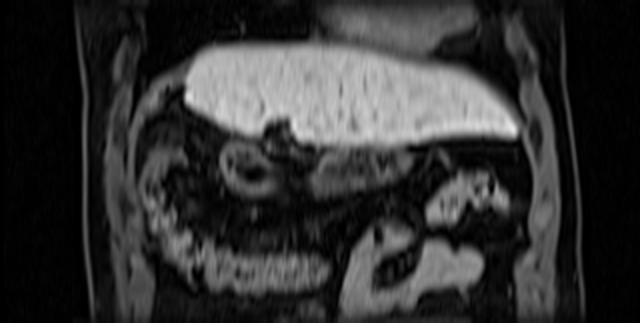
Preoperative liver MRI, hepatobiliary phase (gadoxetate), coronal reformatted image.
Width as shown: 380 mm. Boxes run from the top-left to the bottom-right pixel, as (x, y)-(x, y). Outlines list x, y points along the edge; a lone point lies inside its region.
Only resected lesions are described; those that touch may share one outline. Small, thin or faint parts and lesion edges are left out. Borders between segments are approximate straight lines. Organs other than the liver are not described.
{"segment II (left lateral section, superior)": "(358, 82)", "segment III (left lateral section, inferior)": "(321, 130)", "segment IV (left medial section)": "(241, 87)"}
This slice passes through no resected lesion.